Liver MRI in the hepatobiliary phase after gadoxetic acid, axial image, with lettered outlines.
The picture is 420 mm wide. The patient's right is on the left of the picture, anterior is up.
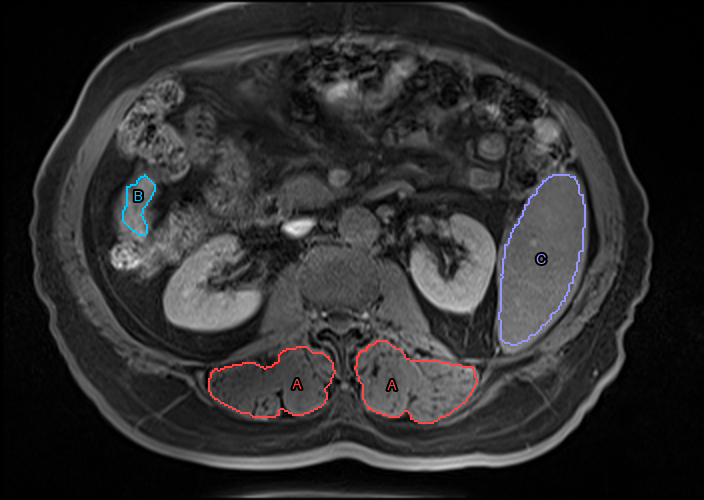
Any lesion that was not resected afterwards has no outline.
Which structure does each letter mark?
A: paraspinal muscle group
B: liver
C: spleen